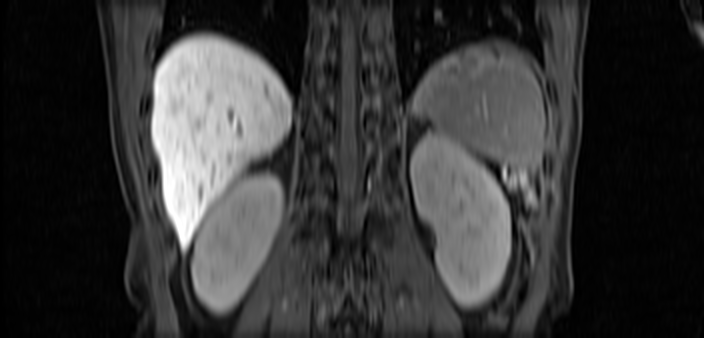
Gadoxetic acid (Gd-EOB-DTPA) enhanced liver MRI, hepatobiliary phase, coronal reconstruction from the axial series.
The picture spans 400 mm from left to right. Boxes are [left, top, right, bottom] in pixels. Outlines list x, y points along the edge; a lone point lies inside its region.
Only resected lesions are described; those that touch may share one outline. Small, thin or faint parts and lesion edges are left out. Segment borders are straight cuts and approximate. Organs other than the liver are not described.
S6 lies at (191, 181). S7: (211, 96).
No lesion that was later resected is cut by this slice.